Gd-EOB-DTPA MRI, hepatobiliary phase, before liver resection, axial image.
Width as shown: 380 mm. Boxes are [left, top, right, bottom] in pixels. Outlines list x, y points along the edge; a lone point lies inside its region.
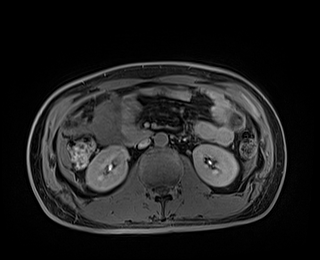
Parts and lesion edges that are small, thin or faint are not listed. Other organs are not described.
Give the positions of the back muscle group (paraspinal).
Right back muscle group (paraspinal): [83, 198, 159, 223]. Left back muscle group (paraspinal): [167, 195, 245, 218].